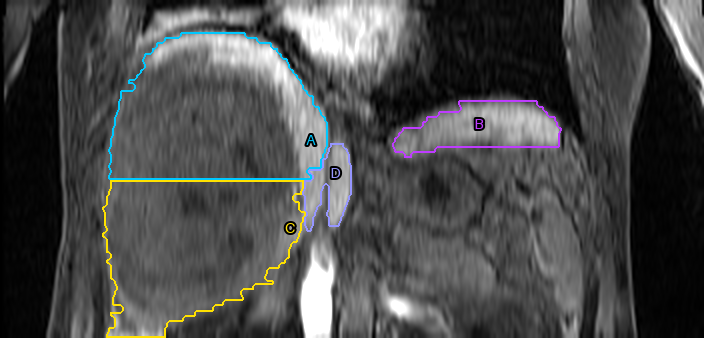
Hepatobiliary-phase MRI of the liver with Gd-EOB-DTPA, coronal reformatted image, with lettered outlines.
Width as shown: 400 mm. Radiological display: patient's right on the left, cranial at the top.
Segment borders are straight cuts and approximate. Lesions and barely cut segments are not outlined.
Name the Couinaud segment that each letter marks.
A: segment 8
B: segment 2
C: segment 5
D: segment 1